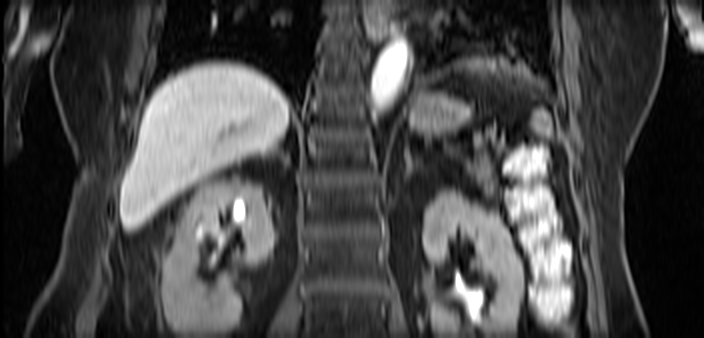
Gd-EOB-DTPA MRI, hepatobiliary phase, before liver resection, coronal reformat.
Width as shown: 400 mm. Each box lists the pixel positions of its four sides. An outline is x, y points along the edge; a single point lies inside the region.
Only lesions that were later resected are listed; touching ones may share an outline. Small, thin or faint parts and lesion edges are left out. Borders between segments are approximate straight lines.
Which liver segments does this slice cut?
Segments VI and VII.
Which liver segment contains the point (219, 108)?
Segment VII.
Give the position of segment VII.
Outline (201, 63) (240, 63) (243, 69) (254, 69) (257, 74) (270, 79) (281, 91) (287, 101) (289, 120) (276, 147) (271, 147) (268, 152) (246, 153) (136, 152) (138, 133) (150, 96) (165, 79) (180, 74) (183, 69) (198, 69).